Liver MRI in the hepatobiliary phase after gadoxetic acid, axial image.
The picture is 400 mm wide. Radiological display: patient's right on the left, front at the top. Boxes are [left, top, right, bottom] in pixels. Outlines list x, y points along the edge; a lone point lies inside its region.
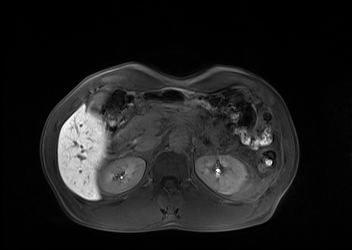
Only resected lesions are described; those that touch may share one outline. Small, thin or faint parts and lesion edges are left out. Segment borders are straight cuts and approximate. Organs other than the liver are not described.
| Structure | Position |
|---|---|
| Couinaud segment V | [58, 105, 106, 149] |
| Couinaud segment VI | [58, 147, 104, 199] |
This slice passes through no resected lesion.